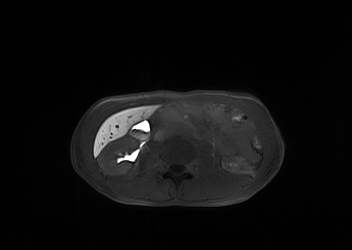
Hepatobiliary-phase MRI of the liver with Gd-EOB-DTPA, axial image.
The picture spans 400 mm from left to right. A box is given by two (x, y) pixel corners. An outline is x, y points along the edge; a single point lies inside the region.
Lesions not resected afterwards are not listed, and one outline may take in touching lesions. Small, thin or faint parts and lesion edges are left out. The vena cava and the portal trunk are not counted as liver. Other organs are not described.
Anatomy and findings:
- Liver: outline (154, 105) (158, 105) (159, 107) (151, 115) (135, 123) (126, 133) (109, 140) (99, 151) (96, 157) (93, 157) (93, 143) (96, 134) (102, 124) (111, 115) (127, 109)
- Right paraspinal muscle group: (143, 188)
- Left paraspinal muscle group: (211, 187)
No lesion that was later resected is cut by this slice.